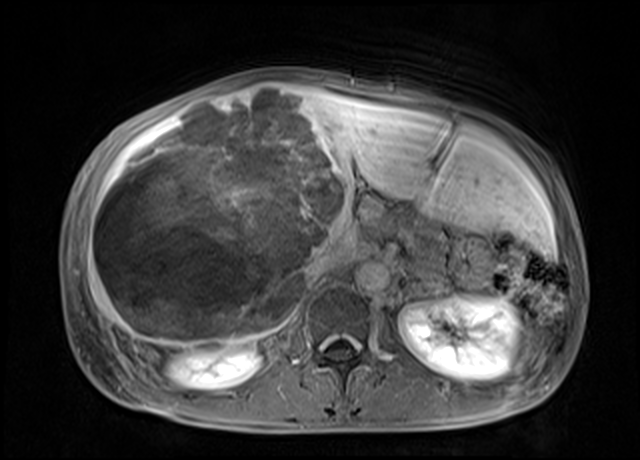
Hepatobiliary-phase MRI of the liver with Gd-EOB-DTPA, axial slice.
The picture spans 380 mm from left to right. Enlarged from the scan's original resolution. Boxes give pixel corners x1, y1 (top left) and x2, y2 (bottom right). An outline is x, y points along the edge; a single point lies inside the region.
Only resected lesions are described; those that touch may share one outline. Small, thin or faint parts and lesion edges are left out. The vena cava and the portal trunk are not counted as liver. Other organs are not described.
Liver: x1=88 y1=82 x2=561 y2=353. The right back muscle group (paraspinal) lies at (282, 400). The left back muscle group (paraspinal) lies at (406, 397). Lesion: x1=92 y1=84 x2=347 y2=353, 174 mm across on this slice, darker than the surrounding parenchyma.